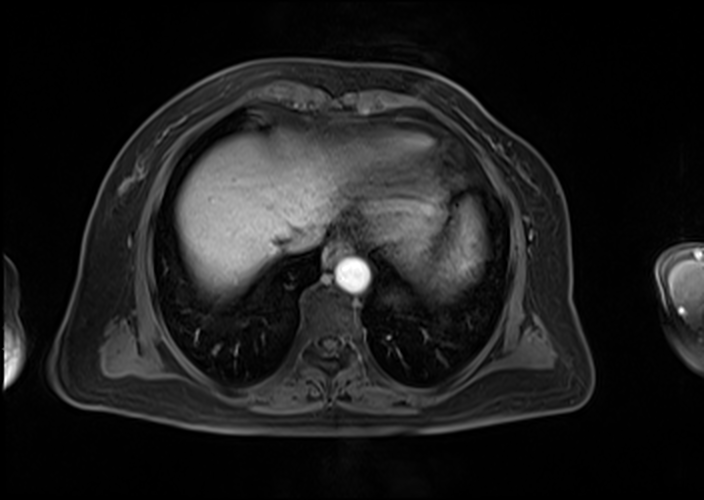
Preoperative liver MRI, hepatobiliary phase (gadoxetate), axial slice.
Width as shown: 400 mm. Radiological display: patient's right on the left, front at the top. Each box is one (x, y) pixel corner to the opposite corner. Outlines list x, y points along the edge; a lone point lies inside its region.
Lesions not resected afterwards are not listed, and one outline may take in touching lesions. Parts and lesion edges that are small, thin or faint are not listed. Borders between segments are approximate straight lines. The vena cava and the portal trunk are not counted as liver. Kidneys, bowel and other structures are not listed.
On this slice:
- Liver: outline 238,140 249,140 270,152 295,158 313,194 313,213 305,225 290,225 289,237 272,241 271,245 277,246 277,253 270,253 269,259 245,281 216,285 196,275 188,265 190,250 182,241 180,206 184,188 198,166 222,146